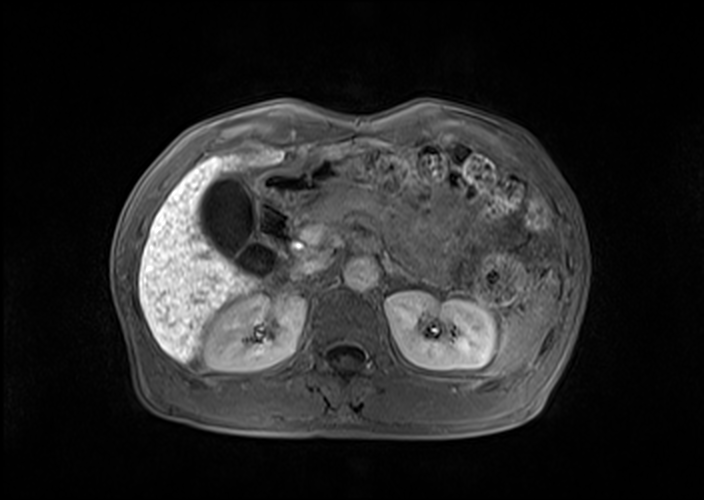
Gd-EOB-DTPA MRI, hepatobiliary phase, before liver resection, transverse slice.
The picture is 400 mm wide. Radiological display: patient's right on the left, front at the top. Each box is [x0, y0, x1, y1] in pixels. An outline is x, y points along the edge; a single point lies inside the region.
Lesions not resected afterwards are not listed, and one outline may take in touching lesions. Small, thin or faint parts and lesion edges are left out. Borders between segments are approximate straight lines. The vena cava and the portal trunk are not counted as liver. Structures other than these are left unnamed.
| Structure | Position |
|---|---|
| liver | outline 266,148 281,148 283,157 277,163 244,163 224,169 199,194 195,206 197,229 203,241 241,276 245,287 230,293 205,318 191,359 180,363 160,347 140,303 140,264 150,228 168,196 202,160 228,154 251,158 |
| spleen | outline 526,316 533,316 537,320 535,333 511,357 506,357 504,355 504,348 514,337 514,332 516,331 520,320 523,320 |
| right back muscle group (paraspinal) | (291, 402) |
| left back muscle group (paraspinal) | [350, 380, 503, 421] |